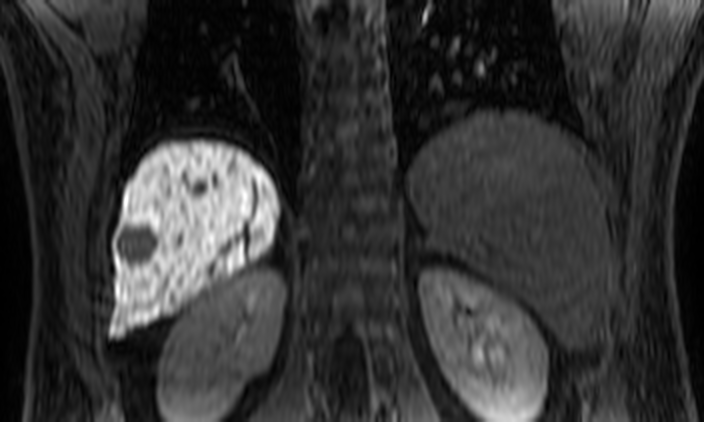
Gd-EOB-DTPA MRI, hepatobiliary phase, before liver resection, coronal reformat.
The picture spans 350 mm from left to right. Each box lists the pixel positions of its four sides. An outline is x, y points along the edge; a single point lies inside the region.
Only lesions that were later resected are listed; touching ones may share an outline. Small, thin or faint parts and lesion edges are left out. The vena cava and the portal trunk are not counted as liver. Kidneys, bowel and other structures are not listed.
Located structures:
- Liver: left=106, top=141, right=281, bottom=337
- Spleen: left=414, top=117, right=605, bottom=345
No resected lesion lies on this slice.